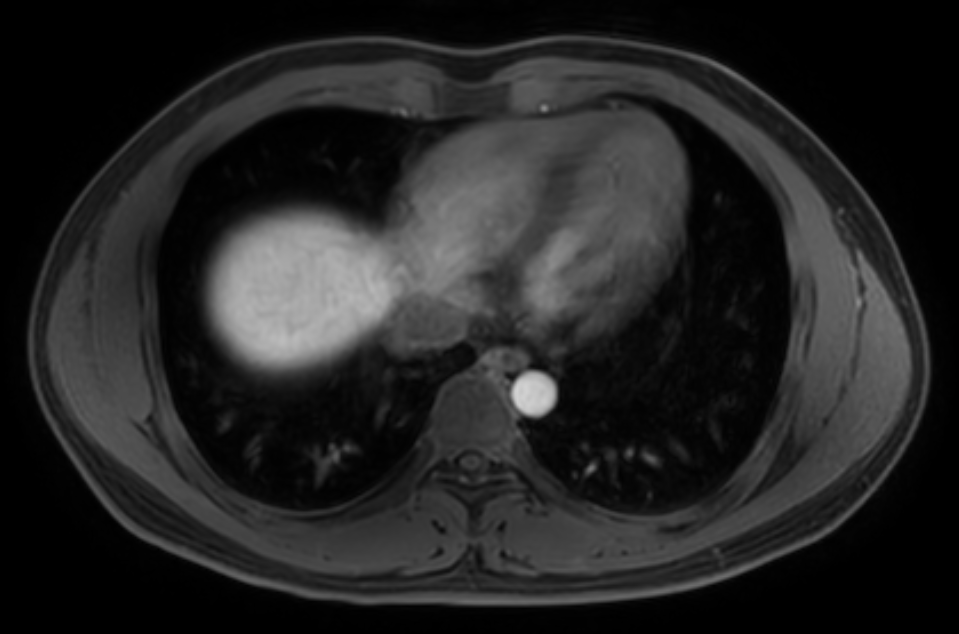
Gd-EOB-DTPA MRI, hepatobiliary phase, before liver resection, axial slice.
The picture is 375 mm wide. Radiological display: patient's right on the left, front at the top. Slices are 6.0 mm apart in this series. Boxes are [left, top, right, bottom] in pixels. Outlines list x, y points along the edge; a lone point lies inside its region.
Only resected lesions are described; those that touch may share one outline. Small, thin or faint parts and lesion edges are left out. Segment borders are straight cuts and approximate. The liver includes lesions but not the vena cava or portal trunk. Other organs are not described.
{"liver": "[215, 216, 385, 364]"}
No resected lesion lies on this slice.